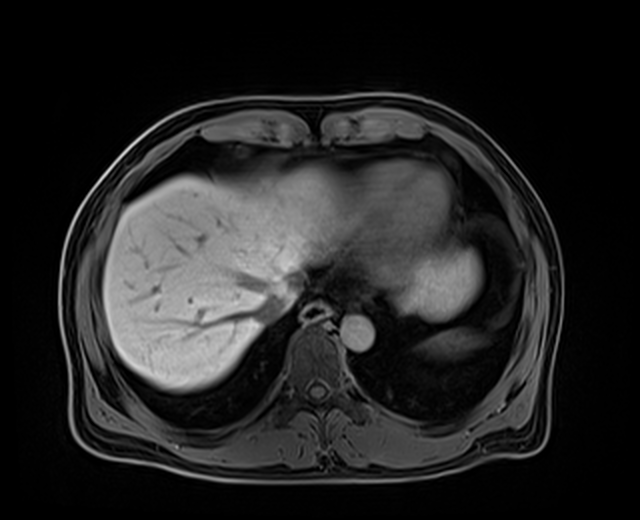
Gd-EOB-DTPA MRI, hepatobiliary phase, before liver resection, transverse slice.
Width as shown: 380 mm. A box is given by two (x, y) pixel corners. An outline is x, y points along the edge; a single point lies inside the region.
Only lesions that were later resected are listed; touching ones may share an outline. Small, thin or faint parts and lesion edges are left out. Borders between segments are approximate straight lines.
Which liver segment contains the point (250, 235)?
Segment 4.
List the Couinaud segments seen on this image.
Segments 1, 2, 4, 7 and 8.